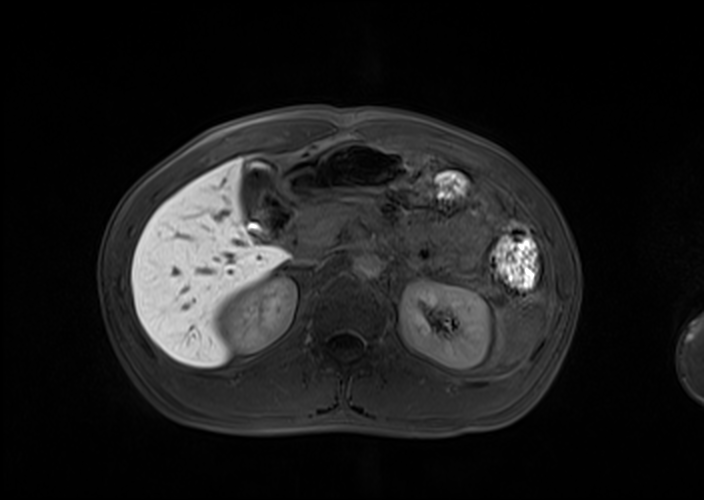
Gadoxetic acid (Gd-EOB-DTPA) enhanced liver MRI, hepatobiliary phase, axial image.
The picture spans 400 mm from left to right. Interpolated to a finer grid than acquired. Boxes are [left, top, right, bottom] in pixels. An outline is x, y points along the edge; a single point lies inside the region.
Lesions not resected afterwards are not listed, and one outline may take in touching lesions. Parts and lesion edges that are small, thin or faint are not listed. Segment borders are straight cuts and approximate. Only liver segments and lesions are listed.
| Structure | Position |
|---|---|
| segment IV (left medial section) | outline 238,156 243,158 239,168 239,209 245,218 243,225 240,225 231,213 219,205 214,205 205,195 190,187 196,178 235,160 |
| segment V (right anterior section, inferior) | outline 186,186 231,214 247,230 256,246 287,250 291,257 274,265 273,269 132,273 134,246 140,241 146,222 166,200 |
| segment VI (right posterior section, inferior) | outline 222,270 271,270 271,275 234,295 217,316 219,337 229,350 229,361 219,367 190,367 166,355 140,325 132,297 132,274 |
No lesion that was later resected is cut by this slice.